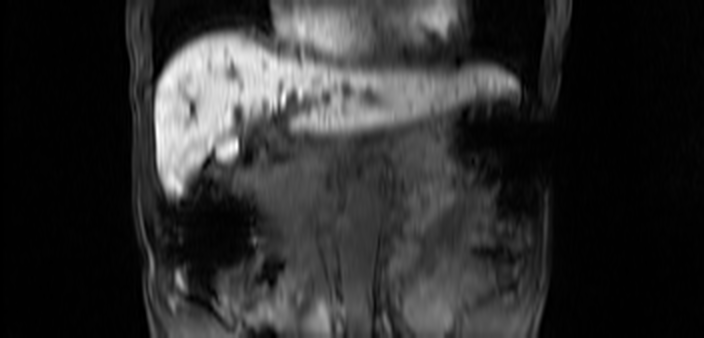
Preoperative liver MRI, hepatobiliary phase (gadoxetate), coronal reconstruction from the axial series.
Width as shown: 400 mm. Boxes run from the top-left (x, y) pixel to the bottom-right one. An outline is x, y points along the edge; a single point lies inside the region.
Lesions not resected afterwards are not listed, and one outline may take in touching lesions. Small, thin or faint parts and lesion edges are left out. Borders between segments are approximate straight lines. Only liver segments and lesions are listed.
Anatomy and findings:
- Segment II (left lateral section, superior): (302, 63) to (519, 110)
- Segment III (left lateral section, inferior): (290, 111) to (443, 136)
- Segment IV (left medial section): outline 241,42 260,42 279,58 312,63 317,88 309,104 296,115 269,115 272,126 235,126 246,88 236,61
- Segment V (right anterior section, inferior): (156, 127) to (223, 194)
- Segment VIII (right anterior section, superior): (152, 32) to (247, 126)